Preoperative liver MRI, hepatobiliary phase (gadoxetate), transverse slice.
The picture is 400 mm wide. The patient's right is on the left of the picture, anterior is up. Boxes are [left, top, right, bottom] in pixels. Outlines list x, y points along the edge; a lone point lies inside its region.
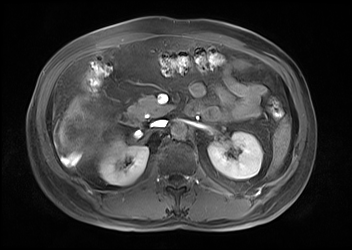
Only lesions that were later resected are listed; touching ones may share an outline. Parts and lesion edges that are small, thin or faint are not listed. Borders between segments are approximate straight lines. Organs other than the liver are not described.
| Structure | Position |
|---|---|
| S5 | [54, 96, 111, 170] |
| liver lesion | [56, 97, 111, 170]; lying in S5; 86 mm across on this slice |